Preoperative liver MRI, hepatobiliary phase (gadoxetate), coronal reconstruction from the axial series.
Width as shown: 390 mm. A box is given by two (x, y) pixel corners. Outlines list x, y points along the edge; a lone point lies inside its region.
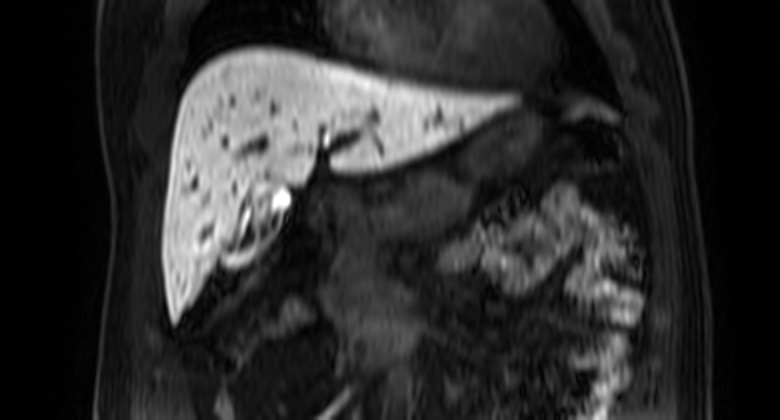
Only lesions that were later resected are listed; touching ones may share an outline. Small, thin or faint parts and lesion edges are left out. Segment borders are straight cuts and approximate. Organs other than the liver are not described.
{"Couinaud segment II": "(360, 104)", "Couinaud segment III": "(365, 155)", "Couinaud segment IV": "(291, 107)", "Couinaud segment V": "(199, 211)", "Couinaud segment VIII": "(217, 120)"}
No resected lesion lies on this slice.